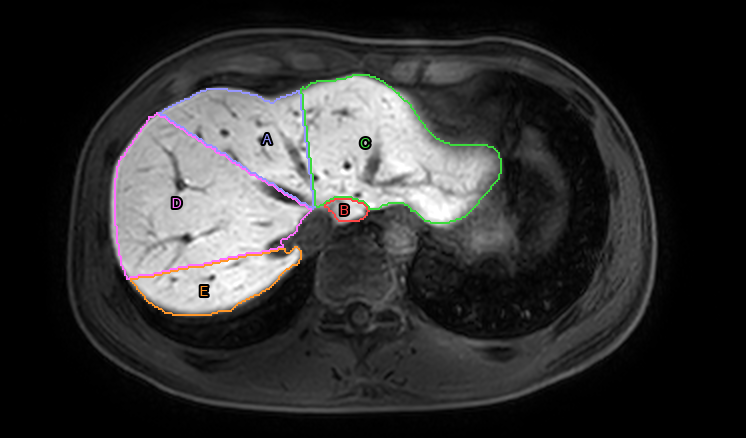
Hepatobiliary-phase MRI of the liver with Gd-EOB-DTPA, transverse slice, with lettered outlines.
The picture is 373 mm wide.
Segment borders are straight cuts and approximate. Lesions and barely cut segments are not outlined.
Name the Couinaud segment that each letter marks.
A: segment IV
B: segment I
C: segment II
D: segment VIII
E: segment VII